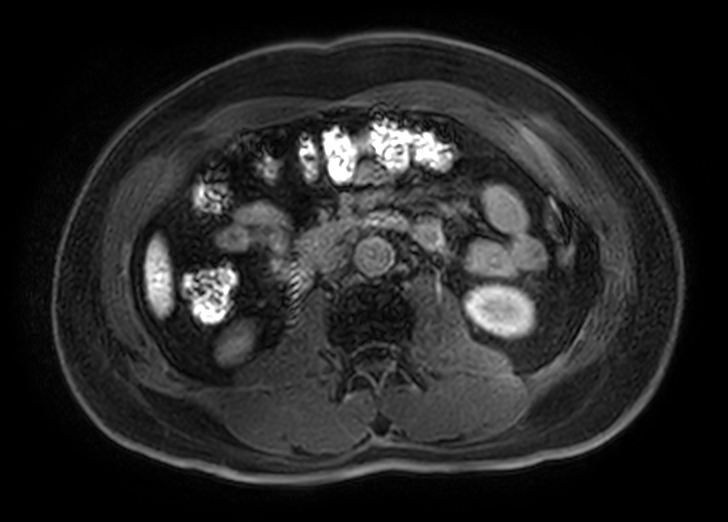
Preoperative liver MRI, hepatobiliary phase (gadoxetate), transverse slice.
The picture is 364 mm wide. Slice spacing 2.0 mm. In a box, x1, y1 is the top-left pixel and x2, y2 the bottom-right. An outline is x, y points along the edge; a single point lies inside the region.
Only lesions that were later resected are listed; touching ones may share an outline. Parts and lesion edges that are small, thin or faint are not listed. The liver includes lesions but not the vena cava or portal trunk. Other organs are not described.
Findings:
- Liver: outline 154,240 159,240 161,242 165,250 165,259 167,260 167,273 169,274 169,281 167,282 169,286 169,305 165,311 158,311 154,307 150,299 150,294 148,293 146,256 148,255 148,248
- Right paraspinal muscle group (erector spinae): outline 304,386 323,388 328,408 339,406 348,394 363,394 367,398 371,413 355,443 337,453 308,453 299,445 274,453 230,435 224,410 232,400 283,394
- Left paraspinal muscle group (erector spinae): outline 450,378 476,382 517,378 527,390 527,405 505,431 485,439 454,433 441,441 416,441 405,429 392,429 392,418 382,411 388,392 394,388 425,392 428,382
This slice passes through no resected lesion.